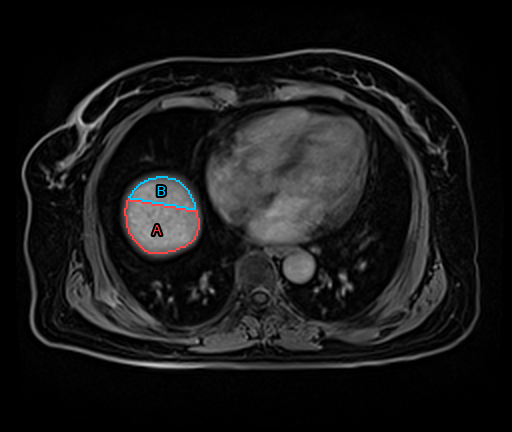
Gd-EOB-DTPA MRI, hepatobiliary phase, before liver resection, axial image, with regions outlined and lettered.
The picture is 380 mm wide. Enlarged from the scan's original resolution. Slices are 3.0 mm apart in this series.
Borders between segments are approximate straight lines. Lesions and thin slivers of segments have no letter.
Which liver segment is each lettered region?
A: segment VIII
B: segment IV